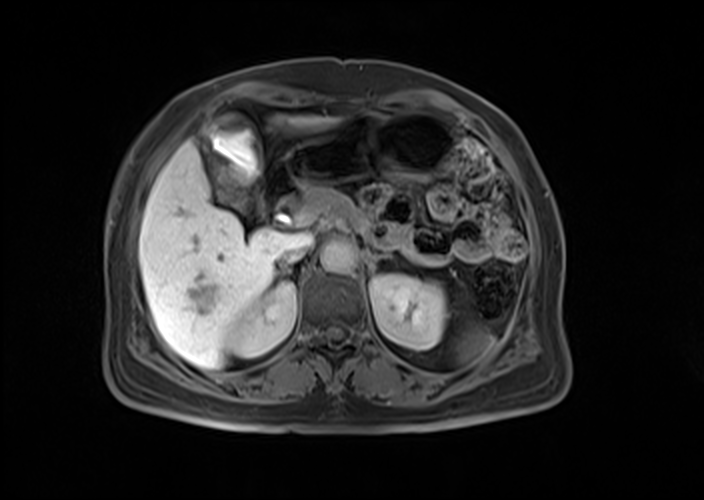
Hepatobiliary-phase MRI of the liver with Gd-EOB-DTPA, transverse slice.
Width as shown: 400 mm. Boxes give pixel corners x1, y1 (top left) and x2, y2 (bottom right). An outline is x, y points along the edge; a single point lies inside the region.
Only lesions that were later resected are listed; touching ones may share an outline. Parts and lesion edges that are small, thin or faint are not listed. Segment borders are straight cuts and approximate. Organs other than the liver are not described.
Segment I occupies outline 304,230 313,234 313,249 284,249 282,234 295,234. Segment V occupies outline 184,142 197,150 209,188 209,205 233,214 243,228 244,238 256,228 279,230 283,242 281,257 140,259 142,214 148,192 160,170. Segment VI: outline 202,258 275,258 271,283 255,303 233,320 223,342 223,367 219,369 196,367 164,343 140,279 140,260.
This slice passes through no resected lesion.